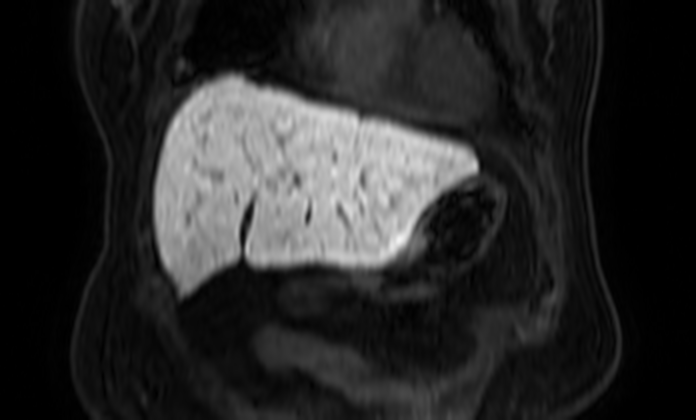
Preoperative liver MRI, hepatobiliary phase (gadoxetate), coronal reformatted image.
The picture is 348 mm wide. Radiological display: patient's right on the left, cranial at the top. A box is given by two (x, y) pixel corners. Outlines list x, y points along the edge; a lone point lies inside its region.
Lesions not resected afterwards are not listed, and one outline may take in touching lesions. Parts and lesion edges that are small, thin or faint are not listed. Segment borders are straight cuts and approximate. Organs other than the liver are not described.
Couinaud segment II is seen at (282, 104)-(473, 159). Couinaud segment III: (242, 160)-(477, 271). Couinaud segment IV lies at outline (227, 76) (298, 96) (309, 104) (311, 122) (283, 149) (283, 162) (257, 181) (239, 229) (237, 262) (177, 295) (172, 273) (158, 258) (158, 244) (172, 230) (154, 206) (158, 165) (184, 105). Couinaud segment V occupies outline (156, 208) (158, 208) (167, 217) (165, 221) (165, 226) (171, 229) (169, 233) (169, 238) (163, 239) (160, 243) (156, 242) (156, 237) (152, 226) (152, 221) (156, 214).
This slice passes through no resected lesion.